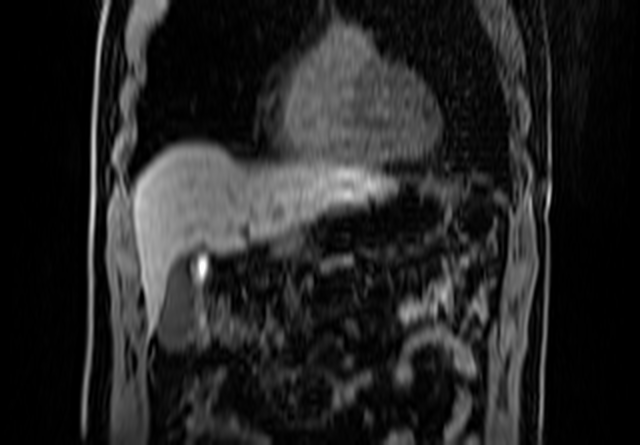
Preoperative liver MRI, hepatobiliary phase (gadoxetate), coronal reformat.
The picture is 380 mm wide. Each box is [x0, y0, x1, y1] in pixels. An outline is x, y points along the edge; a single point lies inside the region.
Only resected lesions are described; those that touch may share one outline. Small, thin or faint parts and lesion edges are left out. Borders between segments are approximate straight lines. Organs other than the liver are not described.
Couinaud segment II: outline 285,162 354,162 357,167 368,167 371,172 390,177 395,185 392,191 383,191 380,196 369,196 366,201 341,201 338,206 329,206 327,211 264,211. Couinaud segment III: outline 261,212 318,212 319,216 315,216 313,221 297,221 294,227 278,232 276,237 251,237 250,228 258,221. Couinaud segment IV is seen at outline 180,142 211,142 243,167 281,170 239,251 191,247 179,252 167,269 159,307 150,307 144,218 136,188 146,168. Couinaud segment V is seen at (152, 312).
This slice passes through no resected lesion.